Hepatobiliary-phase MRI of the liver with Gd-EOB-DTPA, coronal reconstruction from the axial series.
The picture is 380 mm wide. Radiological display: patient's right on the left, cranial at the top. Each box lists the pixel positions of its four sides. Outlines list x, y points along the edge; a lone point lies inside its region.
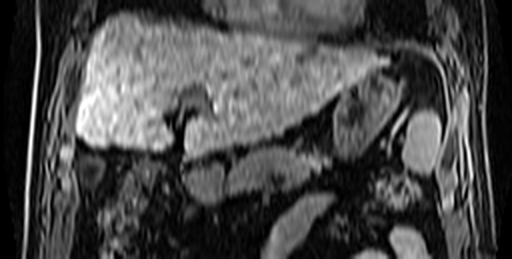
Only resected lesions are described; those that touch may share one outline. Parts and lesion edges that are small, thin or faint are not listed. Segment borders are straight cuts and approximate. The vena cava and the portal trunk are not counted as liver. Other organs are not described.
The liver is seen at left=76, top=16, right=385, bottom=157. The spleen is seen at left=404, top=113, right=439, bottom=173. The lesion occupies left=296, top=40, right=319, bottom=60, lying in segment 2, measuring 21 mm on this slice, hypointense relative to the liver.